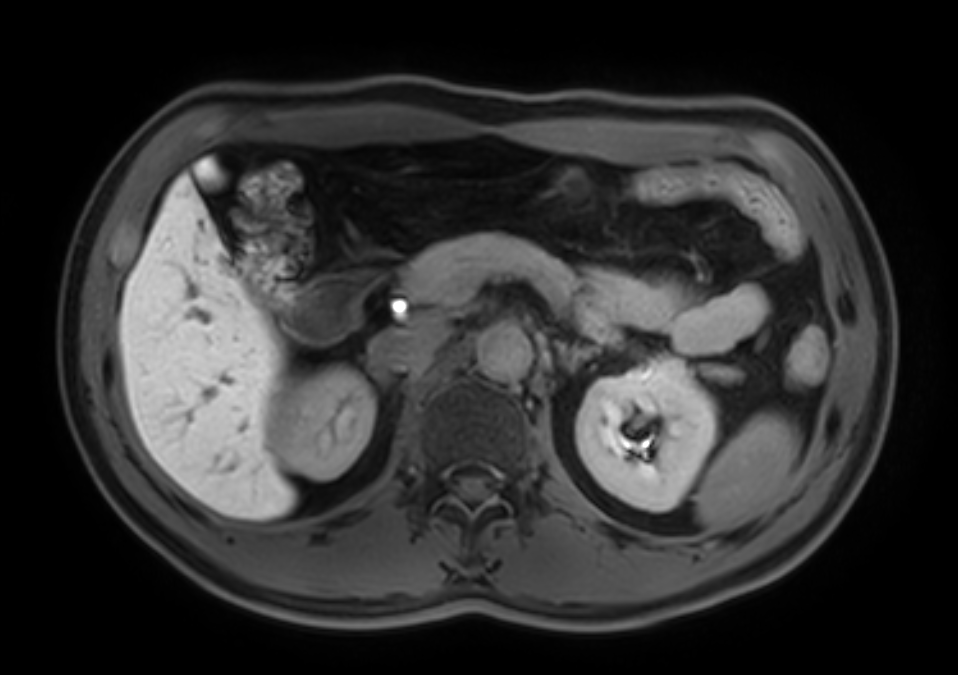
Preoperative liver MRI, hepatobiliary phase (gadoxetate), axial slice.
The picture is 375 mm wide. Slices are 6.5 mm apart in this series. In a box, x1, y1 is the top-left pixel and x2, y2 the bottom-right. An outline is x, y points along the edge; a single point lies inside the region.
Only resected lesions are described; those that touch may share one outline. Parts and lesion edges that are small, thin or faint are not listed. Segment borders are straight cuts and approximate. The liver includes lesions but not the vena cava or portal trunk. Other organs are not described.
Liver: x1=121 y1=178 x2=292 y2=519. The spleen is seen at x1=699 y1=411 x2=795 y2=523. The right paraspinal muscle group (erector spinae) lies at x1=223 y1=505 x2=461 y2=597. The left paraspinal muscle group (erector spinae) is seen at x1=481 y1=513 x2=691 y2=600.
This slice passes through no resected lesion.